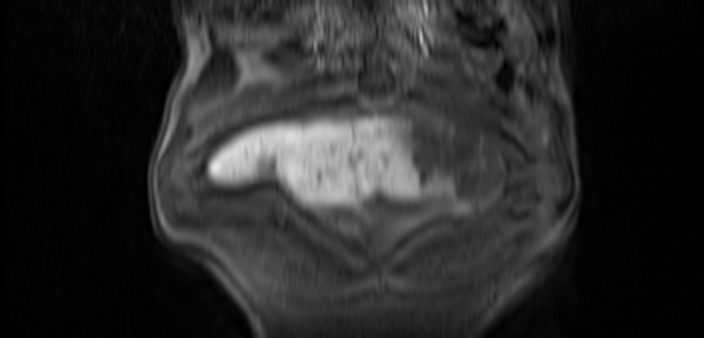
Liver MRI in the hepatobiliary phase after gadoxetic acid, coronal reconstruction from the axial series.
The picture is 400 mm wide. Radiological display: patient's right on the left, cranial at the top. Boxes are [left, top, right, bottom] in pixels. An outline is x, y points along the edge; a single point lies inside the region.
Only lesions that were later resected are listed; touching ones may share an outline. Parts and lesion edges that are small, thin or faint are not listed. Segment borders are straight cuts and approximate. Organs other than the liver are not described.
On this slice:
- Segment 2: outline 408,107 429,116 444,116 453,122 455,132 491,143 499,157 286,157 294,146 297,121 321,121 335,111 406,111
- Segment 3: outline 283,158 499,158 505,165 505,183 503,194 492,205 459,205 456,210 448,205 337,210 334,205 303,205 292,199 288,189 281,189 270,169
- Segment 4: outline 273,121 295,122 293,146 287,149 281,162 274,168 267,168 258,179 250,179 248,184 211,184 204,172 210,154 233,132 270,127
- Lesion: outline 408,107 444,116 455,132 491,143 505,165 503,194 487,194 478,205 456,210 427,205 427,195 444,191 413,189 406,149 394,146; in segments 2 and 3; 74 mm across on this slice; hypointense to the surrounding liver